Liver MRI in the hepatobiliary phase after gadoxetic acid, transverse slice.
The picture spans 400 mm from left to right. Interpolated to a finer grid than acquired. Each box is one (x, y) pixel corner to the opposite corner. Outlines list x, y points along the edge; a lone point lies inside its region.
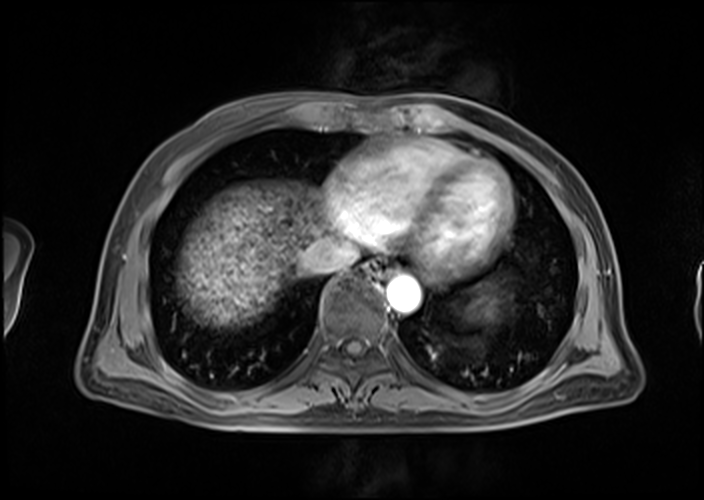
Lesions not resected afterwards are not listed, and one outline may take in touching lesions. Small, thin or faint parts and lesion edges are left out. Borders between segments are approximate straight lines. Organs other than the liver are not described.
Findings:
- Segment IV: outline 238,196 259,196 281,212 283,249 212,211 222,202
- Segment VII: outline 272,286 275,286 273,293 265,301 262,301 257,307 249,311 242,311 233,315 214,315 204,309
- Segment VIII: outline 208,212 227,218 283,250 277,285 207,307 198,305 190,297 186,289 186,256 196,228
No resected lesion lies on this slice.